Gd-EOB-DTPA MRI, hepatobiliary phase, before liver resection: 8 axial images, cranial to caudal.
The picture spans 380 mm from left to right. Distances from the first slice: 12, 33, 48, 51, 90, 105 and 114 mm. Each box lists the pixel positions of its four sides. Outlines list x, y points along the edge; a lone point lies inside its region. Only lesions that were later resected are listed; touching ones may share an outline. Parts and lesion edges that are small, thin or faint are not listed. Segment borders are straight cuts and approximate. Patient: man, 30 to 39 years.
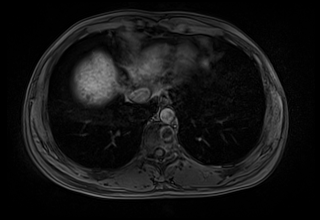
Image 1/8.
Cuts segments VII and VIII.
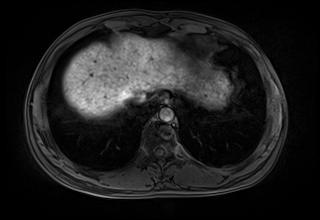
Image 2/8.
Cuts segments II, IV, VII and VIII.
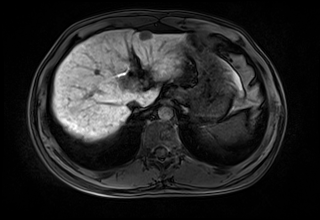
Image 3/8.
Cuts segments I, III, IV, VII and VIII. Hepatic lesion at left=139, top=31, right=152, bottom=40, located in segment III, longest diameter 17 mm here, darker than the surrounding parenchyma.
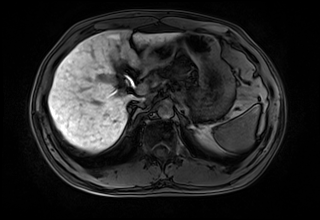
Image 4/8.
Cuts segments III, IV, V and VI.
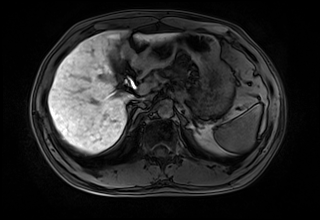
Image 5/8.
Cuts segments III, IV, V and VI.
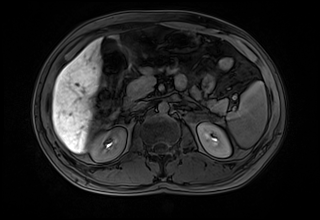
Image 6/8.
Cuts segments V and VI.
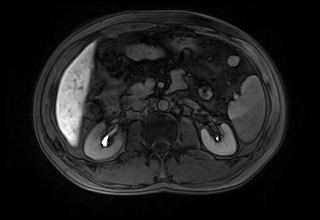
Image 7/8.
Cuts segments V and VI.
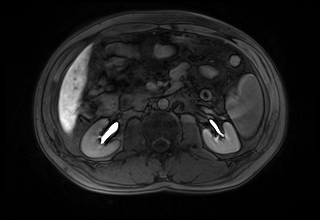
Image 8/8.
Cuts the liver.
Summary: hepatic lesion in segment III, up to 17 mm across; later resected. Histology of the resected specimen: hepatocellular carcinoma. Pathology of the surrounding liver: fibrosis or cirrhosis.